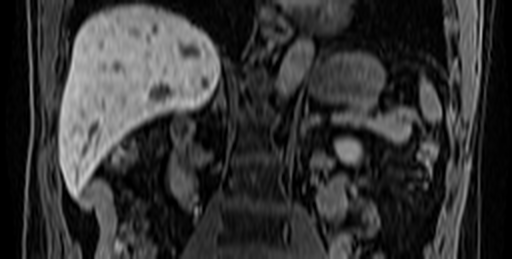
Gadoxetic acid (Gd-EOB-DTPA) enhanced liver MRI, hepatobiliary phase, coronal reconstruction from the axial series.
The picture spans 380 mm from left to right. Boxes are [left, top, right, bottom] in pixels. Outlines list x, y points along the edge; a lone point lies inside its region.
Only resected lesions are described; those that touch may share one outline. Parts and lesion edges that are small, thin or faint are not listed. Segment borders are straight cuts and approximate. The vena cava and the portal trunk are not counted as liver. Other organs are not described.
Liver: [58, 4, 219, 197]. Spleen: outline 418,69 423,69 425,83 432,85 437,90 435,95 439,98 441,106 439,120 428,120 424,116 424,106 422,104 424,86 420,79 422,74.
No resected lesion lies on this slice.